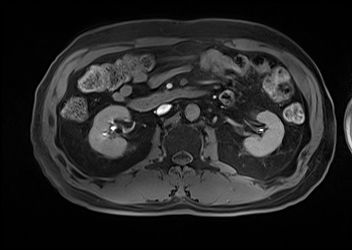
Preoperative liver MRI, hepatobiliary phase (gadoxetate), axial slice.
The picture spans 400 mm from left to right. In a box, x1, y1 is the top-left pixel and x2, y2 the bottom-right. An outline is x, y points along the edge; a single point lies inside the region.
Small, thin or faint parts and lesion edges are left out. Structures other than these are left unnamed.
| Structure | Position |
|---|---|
| right paraspinal muscle group | x1=103 y1=170 x2=177 y2=201 |
| left paraspinal muscle group | x1=184 y1=171 x2=262 y2=203 |